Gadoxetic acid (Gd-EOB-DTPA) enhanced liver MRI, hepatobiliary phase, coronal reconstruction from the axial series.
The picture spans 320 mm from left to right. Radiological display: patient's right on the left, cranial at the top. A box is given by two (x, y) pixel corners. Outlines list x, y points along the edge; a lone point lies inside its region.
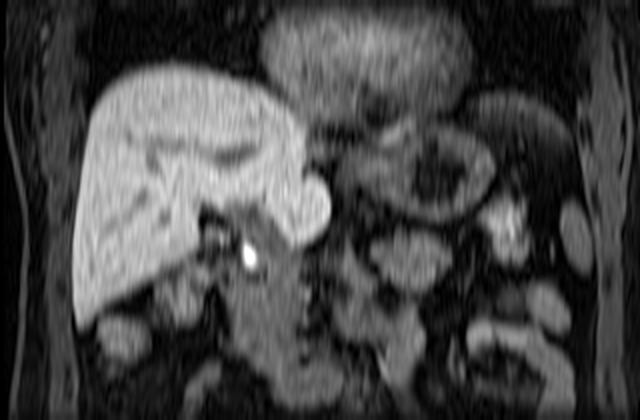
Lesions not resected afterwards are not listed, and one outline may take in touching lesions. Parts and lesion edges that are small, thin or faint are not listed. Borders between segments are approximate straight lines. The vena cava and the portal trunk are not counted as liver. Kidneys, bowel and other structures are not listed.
Liver: outline (155, 63) (186, 63) (189, 70) (232, 77) (245, 91) (264, 91) (290, 112) (303, 134) (303, 166) (325, 183) (331, 204) (325, 229) (306, 244) (289, 244) (260, 202) (201, 202) (197, 243) (186, 258) (159, 265) (148, 279) (103, 300) (88, 321) (77, 321) (72, 246) (92, 113) (121, 77) (152, 70). Spleen: outline (569, 203) (575, 204) (577, 215) (582, 217) (583, 222) (587, 225) (591, 257) (587, 260) (586, 265) (577, 265) (576, 260) (570, 257) (564, 236) (562, 218) (566, 215).